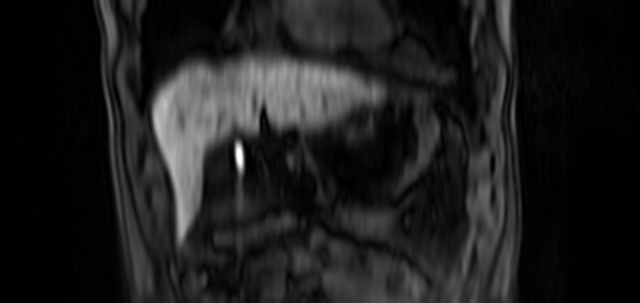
Gd-EOB-DTPA MRI, hepatobiliary phase, before liver resection, coronal reconstruction from the axial series.
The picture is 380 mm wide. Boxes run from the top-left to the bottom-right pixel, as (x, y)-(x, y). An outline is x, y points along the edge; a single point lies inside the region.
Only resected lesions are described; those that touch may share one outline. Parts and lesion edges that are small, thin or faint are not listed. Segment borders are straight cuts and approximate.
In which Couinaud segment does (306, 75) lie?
Segment II.
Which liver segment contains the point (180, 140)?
Segment V.
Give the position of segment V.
Outline (154, 121) (194, 121) (203, 147) (201, 190) (182, 231) (178, 230) (178, 208) (170, 167) (156, 135).
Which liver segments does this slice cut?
Segments II, III, IV, V and VIII.